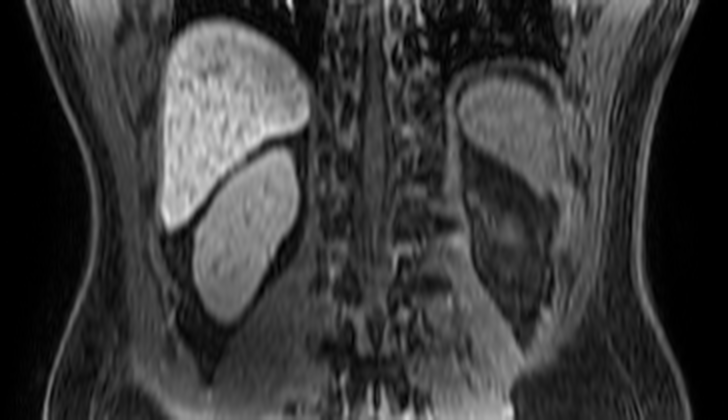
Gadoxetic acid (Gd-EOB-DTPA) enhanced liver MRI, hepatobiliary phase, coronal reformatted image.
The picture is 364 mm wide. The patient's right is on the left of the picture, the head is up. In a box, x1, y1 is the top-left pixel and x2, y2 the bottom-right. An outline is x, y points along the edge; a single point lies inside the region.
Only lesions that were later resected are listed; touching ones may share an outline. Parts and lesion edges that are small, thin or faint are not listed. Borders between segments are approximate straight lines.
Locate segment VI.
Outline 165,124 299,124 299,126 294,131 287,131 284,135 273,135 270,139 263,139 215,181 205,198 182,223 169,227 162,214 160,202 164,186.
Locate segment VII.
Outline 205,20 240,24 264,36 293,61 307,93 307,114 302,123 166,123 170,57 180,37.
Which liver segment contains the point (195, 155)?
Segment VI.
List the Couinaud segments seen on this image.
Segments VI and VII.